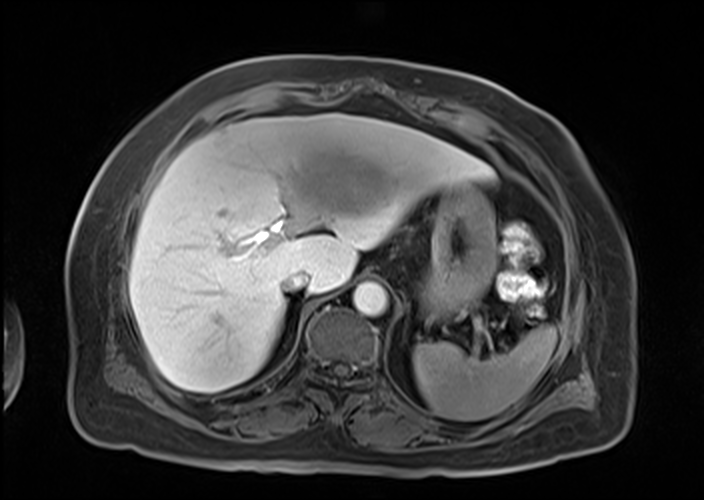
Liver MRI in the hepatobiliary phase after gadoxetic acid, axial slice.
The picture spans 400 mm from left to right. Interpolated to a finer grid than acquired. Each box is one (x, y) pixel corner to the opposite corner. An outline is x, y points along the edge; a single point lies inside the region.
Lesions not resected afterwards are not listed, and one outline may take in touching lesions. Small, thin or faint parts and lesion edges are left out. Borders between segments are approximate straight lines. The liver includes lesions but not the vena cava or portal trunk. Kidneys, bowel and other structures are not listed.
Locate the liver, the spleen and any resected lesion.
Liver: outline 318,114 363,116 427,132 487,162 495,179 466,179 424,191 393,231 371,249 357,250 351,277 335,289 308,293 310,274 305,271 280,281 285,300 281,331 271,353 247,379 215,391 170,383 138,331 128,283 140,216 152,190 180,152 212,130 262,116. The spleen lies at outline 538,330 553,332 549,353 521,393 497,413 479,417 442,415 428,401 426,392 420,389 414,361 418,346 449,344 468,360 489,362 513,352 526,336. The hepatic lesion occupies outline 324,148 359,152 385,174 389,197 377,213 361,217 314,215 296,199 292,189 292,164 298,158, located in segment II, 58 mm across on this slice, darker than the surrounding parenchyma.